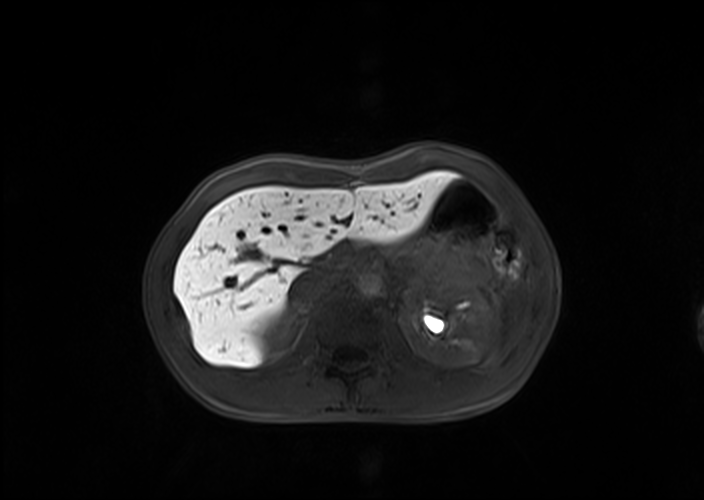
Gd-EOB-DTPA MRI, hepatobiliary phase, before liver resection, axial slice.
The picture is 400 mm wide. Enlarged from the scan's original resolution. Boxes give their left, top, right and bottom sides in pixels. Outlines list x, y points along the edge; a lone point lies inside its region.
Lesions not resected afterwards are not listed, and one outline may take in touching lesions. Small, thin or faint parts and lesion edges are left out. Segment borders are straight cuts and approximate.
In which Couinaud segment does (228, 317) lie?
Segment VI (right posterior section, inferior).
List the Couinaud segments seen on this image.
Segments III, IV, V and VI.
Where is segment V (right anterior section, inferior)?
Outline (248, 188) (259, 196) (305, 256) (305, 267) (289, 287) (222, 277) (182, 269) (178, 265) (200, 220) (228, 196).
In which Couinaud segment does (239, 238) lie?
Segment V (right anterior section, inferior).